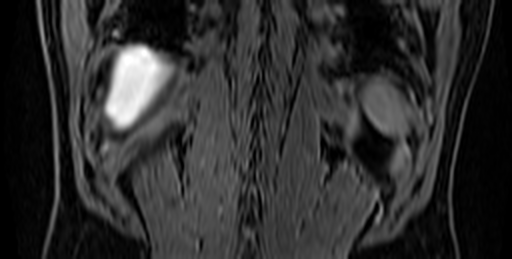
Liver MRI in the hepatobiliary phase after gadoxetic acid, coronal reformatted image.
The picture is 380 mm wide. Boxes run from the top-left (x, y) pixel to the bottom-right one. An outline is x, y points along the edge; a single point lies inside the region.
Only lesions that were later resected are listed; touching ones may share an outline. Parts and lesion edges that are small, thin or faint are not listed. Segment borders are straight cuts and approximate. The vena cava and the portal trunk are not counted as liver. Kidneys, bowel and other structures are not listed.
{"liver": "outline 126,49 149,49 151,55 159,61 161,71 153,95 139,110 137,116 129,124 116,124 108,116 106,106 114,83 116,65", "spleen": "outline 371,89 378,89 381,93 392,93 397,108 403,110 399,114 401,124 394,133 379,133 376,126 368,120 370,114 364,112 362,98"}